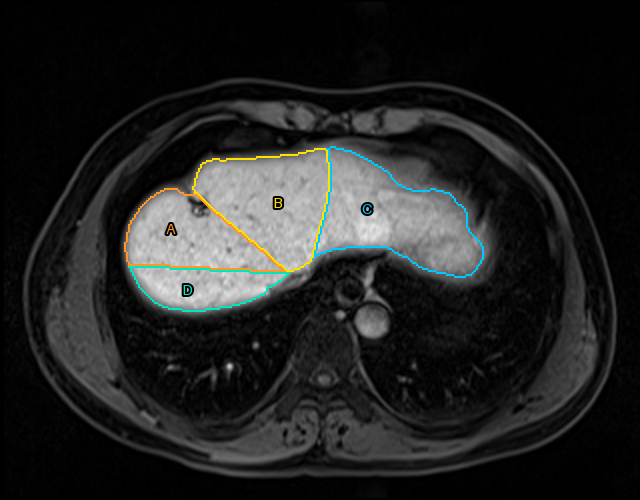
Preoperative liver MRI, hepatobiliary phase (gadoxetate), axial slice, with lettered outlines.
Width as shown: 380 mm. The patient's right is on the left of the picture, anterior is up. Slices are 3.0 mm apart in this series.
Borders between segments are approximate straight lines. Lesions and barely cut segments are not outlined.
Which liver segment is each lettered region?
A: Couinaud segment VIII
B: Couinaud segment IV
C: Couinaud segment II
D: Couinaud segment VII